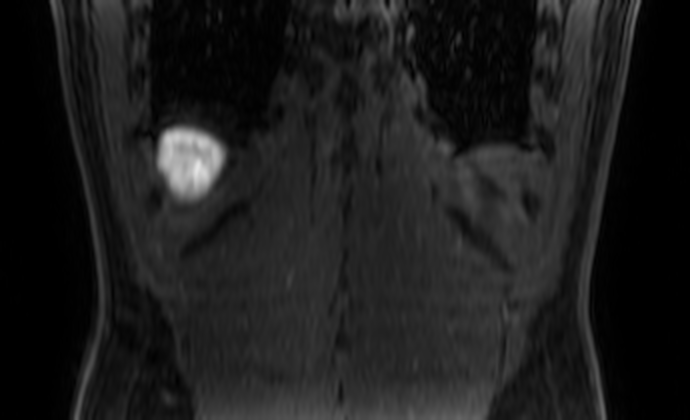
Gd-EOB-DTPA MRI, hepatobiliary phase, before liver resection, coronal reformat.
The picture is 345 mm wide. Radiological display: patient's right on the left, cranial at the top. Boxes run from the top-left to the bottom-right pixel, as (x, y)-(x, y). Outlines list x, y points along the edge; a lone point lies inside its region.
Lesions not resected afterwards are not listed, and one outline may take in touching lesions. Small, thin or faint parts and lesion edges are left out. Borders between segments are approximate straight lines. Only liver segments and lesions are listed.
Segment VI occupies outline (166, 168) (217, 168) (217, 170) (213, 173) (207, 186) (200, 191) (179, 191) (174, 186). Segment VII lies at outline (177, 128) (208, 136) (221, 153) (219, 166) (165, 167) (162, 162) (162, 141) (167, 132) (174, 132).
No resected lesion lies on this slice.